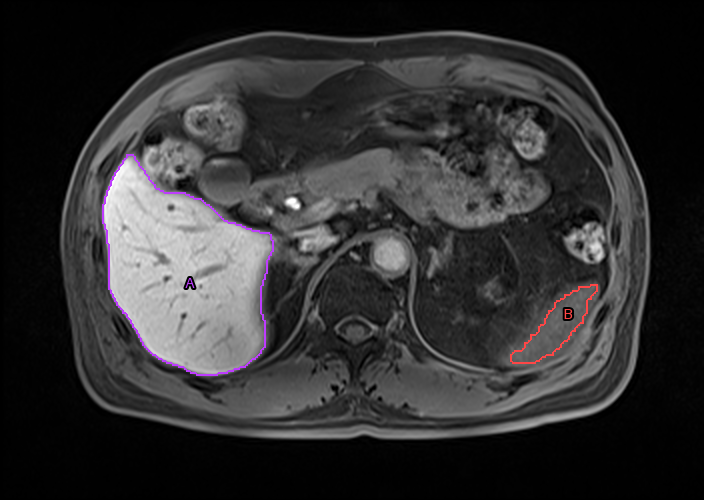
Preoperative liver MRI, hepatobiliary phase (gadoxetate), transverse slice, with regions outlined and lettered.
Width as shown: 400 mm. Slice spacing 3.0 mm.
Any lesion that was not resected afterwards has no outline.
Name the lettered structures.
A: liver
B: spleen